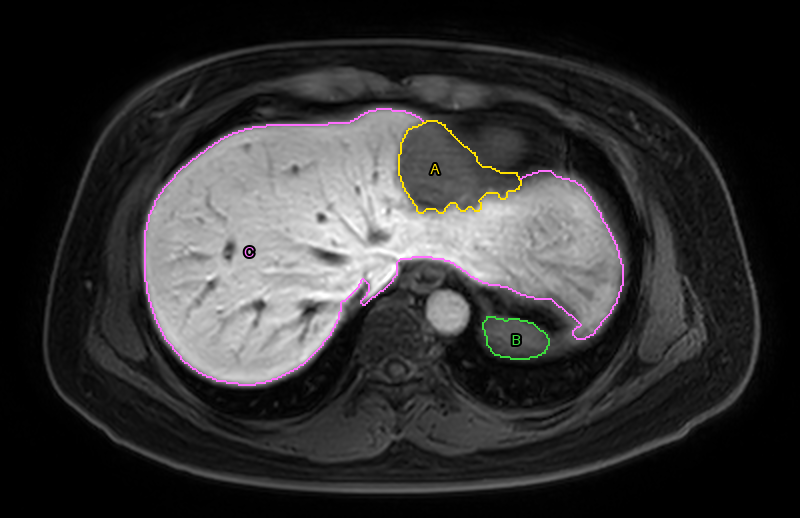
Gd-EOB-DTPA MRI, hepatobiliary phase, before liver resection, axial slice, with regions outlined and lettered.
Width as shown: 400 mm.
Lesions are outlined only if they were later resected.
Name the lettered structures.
A: liver lesion (later resected)
B: spleen
C: liver